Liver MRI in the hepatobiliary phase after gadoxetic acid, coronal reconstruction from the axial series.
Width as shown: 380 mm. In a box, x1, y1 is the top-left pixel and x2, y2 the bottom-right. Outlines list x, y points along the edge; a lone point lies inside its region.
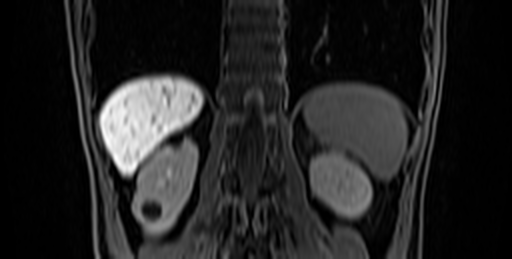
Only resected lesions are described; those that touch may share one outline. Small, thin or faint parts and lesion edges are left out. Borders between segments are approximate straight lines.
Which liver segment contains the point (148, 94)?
S7.
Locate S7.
x1=102 y1=77 x2=205 y2=113.
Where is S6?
Outline 102,113 194,113 195,116 189,124 183,124 176,133 166,137 160,145 154,145 135,167 133,176 125,177 124,171 112,160 112,154 102,144 102,134 98,132 102,128.
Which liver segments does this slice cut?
S6 and S7.